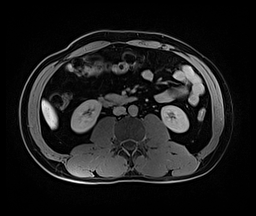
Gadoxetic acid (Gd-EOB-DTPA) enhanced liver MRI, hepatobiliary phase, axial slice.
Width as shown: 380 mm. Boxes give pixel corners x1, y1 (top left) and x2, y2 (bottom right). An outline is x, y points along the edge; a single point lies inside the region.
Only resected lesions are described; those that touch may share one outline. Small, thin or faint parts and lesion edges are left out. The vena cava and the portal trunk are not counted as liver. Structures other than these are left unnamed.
{"liver": "x1=42 y1=101 x2=56 y2=127", "right paraspinal muscle group": "x1=66 y1=150 x2=126 y2=176", "left paraspinal muscle group": "x1=135 y1=150 x2=198 y2=176"}